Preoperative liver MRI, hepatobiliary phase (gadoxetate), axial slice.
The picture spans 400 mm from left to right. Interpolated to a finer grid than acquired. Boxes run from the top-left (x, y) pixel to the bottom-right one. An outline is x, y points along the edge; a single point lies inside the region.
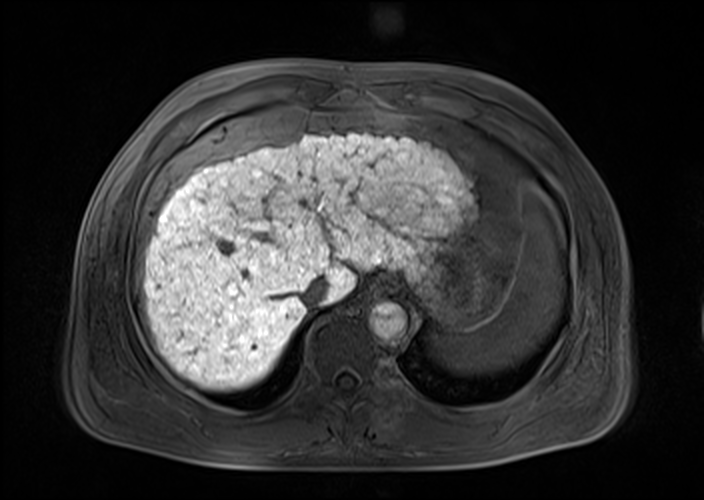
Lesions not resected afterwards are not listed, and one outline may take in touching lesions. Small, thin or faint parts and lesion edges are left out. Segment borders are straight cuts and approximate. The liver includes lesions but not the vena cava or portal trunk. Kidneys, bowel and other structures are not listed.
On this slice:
- Liver: (144, 132) to (477, 391)
- Spleen: outline 530,214 545,216 553,244 557,303 551,308 549,321 525,353 505,363 460,365 448,361 444,340 452,334 487,328 500,319 518,291 522,258 530,241
No resected lesion lies on this slice.